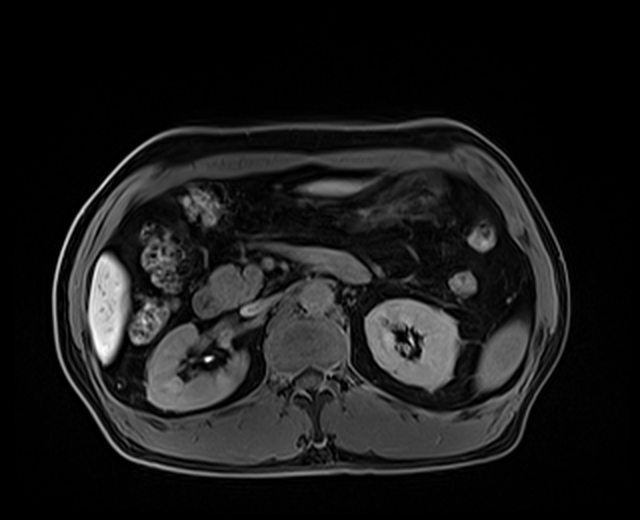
Gd-EOB-DTPA MRI, hepatobiliary phase, before liver resection, axial slice.
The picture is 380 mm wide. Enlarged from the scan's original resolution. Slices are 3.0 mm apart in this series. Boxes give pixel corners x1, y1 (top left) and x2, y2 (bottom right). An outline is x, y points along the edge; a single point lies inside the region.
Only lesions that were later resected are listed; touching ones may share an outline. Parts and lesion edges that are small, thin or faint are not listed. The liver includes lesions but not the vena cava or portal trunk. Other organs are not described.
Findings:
- Liver: outline 104,254 109,254 123,266 131,296 125,337 107,363 98,355 90,323 92,278
- Spleen: outline 508,324 519,324 525,328 519,359 503,381 498,381 491,387 484,387 480,383 482,354 486,344 494,339 494,334 507,328
- Right paraspinal muscle group: outline 264,398 273,398 282,410 291,406 303,412 307,427 303,437 295,442 295,455 226,461 178,453 164,447 158,439 158,434 168,428 197,428 235,418 244,410 255,408
- Left paraspinal muscle group: outline 354,390 369,392 394,414 414,422 420,418 467,422 491,414 493,423 483,439 467,451 426,451 419,455 348,451 322,435 318,414 324,404 341,402
This slice passes through no resected lesion.